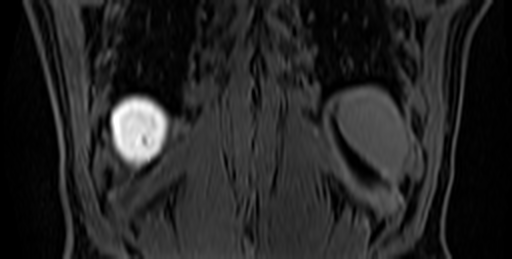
Gd-EOB-DTPA MRI, hepatobiliary phase, before liver resection, coronal reformatted image.
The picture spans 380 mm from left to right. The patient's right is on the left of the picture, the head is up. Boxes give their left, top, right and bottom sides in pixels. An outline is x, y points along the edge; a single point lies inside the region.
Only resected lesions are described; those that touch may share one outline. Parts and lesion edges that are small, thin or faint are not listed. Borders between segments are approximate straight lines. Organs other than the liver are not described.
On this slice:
- Couinaud segment VI: outline (127, 101) (148, 101) (165, 118) (163, 140) (157, 152) (146, 161) (129, 161) (120, 152) (114, 140) (112, 118) (116, 110)